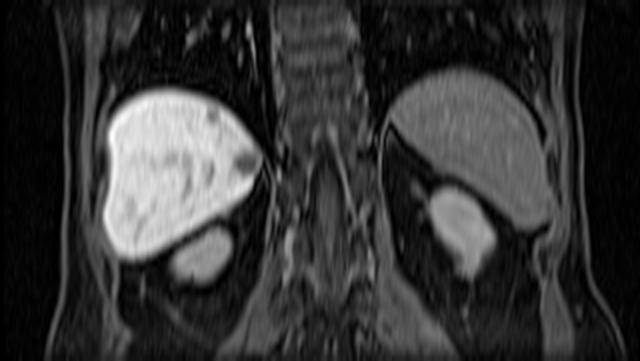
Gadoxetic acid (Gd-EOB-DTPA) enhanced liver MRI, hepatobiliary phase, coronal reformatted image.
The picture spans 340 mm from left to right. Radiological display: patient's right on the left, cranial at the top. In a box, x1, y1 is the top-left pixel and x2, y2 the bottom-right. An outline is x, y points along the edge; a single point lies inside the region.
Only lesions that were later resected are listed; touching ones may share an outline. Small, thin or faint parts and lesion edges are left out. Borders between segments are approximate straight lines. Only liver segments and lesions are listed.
S6 lies at x1=102 y1=158 x2=261 y2=258. S7 occupies x1=108 y1=90 x2=259 y2=157. Liver lesion 1 occupies x1=180 y1=152 x2=193 y2=174, in S6, measuring 12 mm on this slice, darker than the surrounding parenchyma. Liver lesion 2 occupies x1=206 y1=102 x2=227 y2=129, lying in S7, 17 mm across on this slice, darker than the surrounding parenchyma. Liver lesion 3 is seen at x1=234 y1=147 x2=261 y2=179, located in S6 with extension into S7, longest diameter 20 mm here, hypointense to the surrounding liver.